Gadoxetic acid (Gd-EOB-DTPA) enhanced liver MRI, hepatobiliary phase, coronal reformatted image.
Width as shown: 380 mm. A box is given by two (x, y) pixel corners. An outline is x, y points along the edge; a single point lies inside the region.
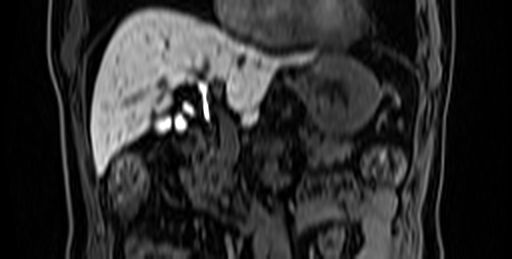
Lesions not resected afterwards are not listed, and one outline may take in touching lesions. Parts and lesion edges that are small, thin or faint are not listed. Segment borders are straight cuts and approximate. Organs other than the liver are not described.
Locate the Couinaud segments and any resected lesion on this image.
Segment I (caudate lobe): (240, 101)-(257, 124). Segment II (left lateral section, superior): outline (235, 40) (247, 49) (263, 53) (265, 57) (279, 57) (282, 61) (284, 57) (294, 57) (296, 53) (311, 53) (311, 59) (304, 60) (302, 64) (278, 64) (266, 88) (228, 88) (230, 69) (234, 67) (232, 53). Segment III (left lateral section, inferior) lies at outline (228, 89) (265, 89) (265, 91) (257, 104) (254, 104) (252, 100) (245, 100) (238, 112) (230, 104). Segment IV (left medial section) is seen at outline (211, 24) (214, 28) (218, 28) (220, 32) (224, 32) (233, 41) (233, 51) (231, 53) (233, 67) (229, 69) (227, 80) (209, 80) (206, 76) (210, 63). Segment V (right anterior section, inferior) is seen at (90, 81)-(181, 173). Segment VIII (right anterior section, superior) occupies (96, 8)-(209, 80).
This slice passes through no resected lesion.